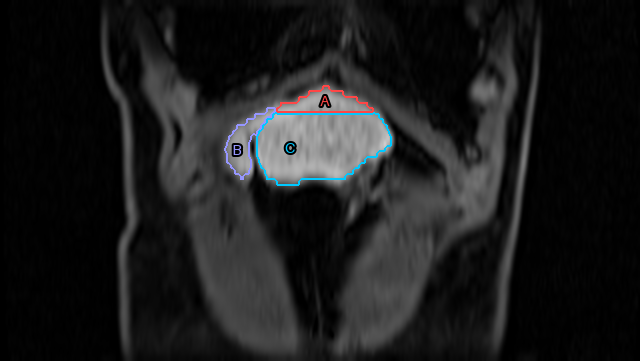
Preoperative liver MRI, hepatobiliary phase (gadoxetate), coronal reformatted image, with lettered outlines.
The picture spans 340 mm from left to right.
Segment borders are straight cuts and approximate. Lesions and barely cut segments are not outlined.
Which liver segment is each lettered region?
A: S2
B: S4
C: S3